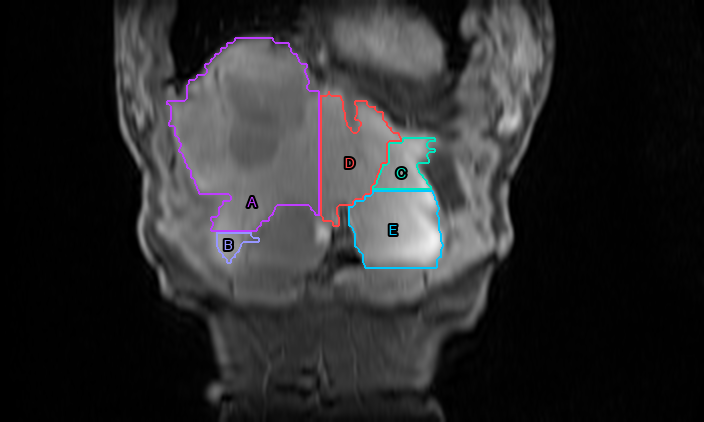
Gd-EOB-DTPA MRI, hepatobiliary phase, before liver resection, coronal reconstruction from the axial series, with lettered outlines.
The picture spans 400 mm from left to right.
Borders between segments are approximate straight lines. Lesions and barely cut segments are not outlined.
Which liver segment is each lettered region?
A: Couinaud segment VIII
B: Couinaud segment V
C: Couinaud segment II
D: Couinaud segment IV
E: Couinaud segment III